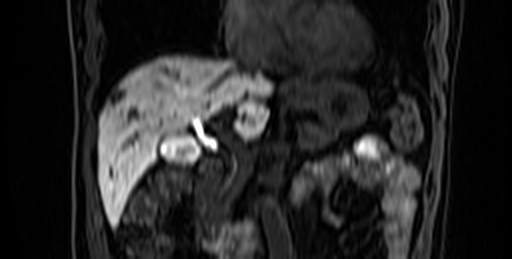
Gadoxetic acid (Gd-EOB-DTPA) enhanced liver MRI, hepatobiliary phase, coronal reformatted image.
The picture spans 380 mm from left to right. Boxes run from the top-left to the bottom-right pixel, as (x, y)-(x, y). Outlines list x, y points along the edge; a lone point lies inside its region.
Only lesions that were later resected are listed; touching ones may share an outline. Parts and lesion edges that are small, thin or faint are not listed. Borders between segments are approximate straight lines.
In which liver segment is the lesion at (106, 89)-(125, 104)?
Segment VIII.
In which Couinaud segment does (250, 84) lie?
Segment II (left lateral section, superior).
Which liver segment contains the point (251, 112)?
Segment I (caudate lobe).
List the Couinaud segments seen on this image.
Segments I, II, IV, V and VIII.